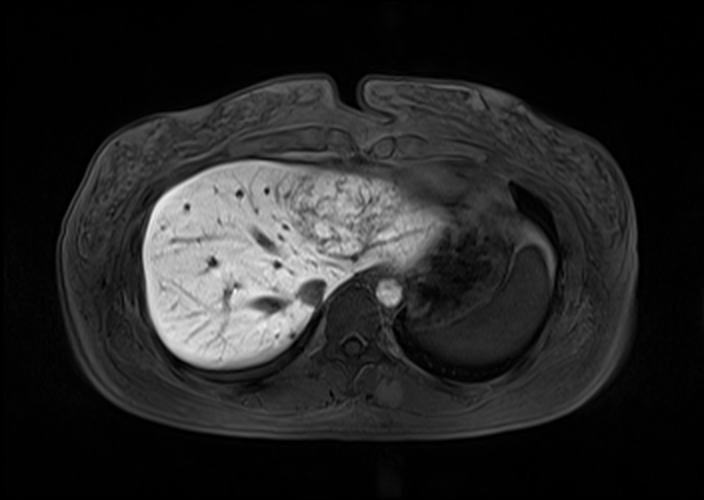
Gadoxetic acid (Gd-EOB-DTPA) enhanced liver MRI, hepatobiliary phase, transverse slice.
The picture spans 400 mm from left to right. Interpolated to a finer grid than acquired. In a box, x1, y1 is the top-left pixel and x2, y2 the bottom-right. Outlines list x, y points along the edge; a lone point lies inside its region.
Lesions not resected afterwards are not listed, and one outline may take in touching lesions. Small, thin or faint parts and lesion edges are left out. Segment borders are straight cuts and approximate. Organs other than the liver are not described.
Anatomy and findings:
- Segment I: outline 322,260 333,260 334,262 339,262 340,264 351,268 351,271 353,272 353,275 349,279 342,281 327,296 327,299 324,299 326,282 323,279 312,279 312,268
- Segment II: outline 326,170 387,182 405,190 413,205 431,212 445,231 429,251 409,265 384,263 352,271 351,267 328,259 330,184
- Segment IV: outline 234,160 267,160 302,168 325,166 329,184 327,259 318,261 313,267 306,265 206,173 214,166
- Segment VII: outline 294,294 306,306 313,306 307,323 279,355 245,369 206,369 186,361 164,343 150,321 150,314 171,314
- Segment VIII: outline 198,172 211,176 309,266 311,279 300,285 293,295 150,313 146,303 142,242 154,204 172,186
- Hepatic lesion: outline 328,170 387,182 393,188 393,217 389,227 355,259 332,259 314,251 294,225 294,206 300,194 316,176; located in segment II with extension into segment IV; longest diameter 60 mm here